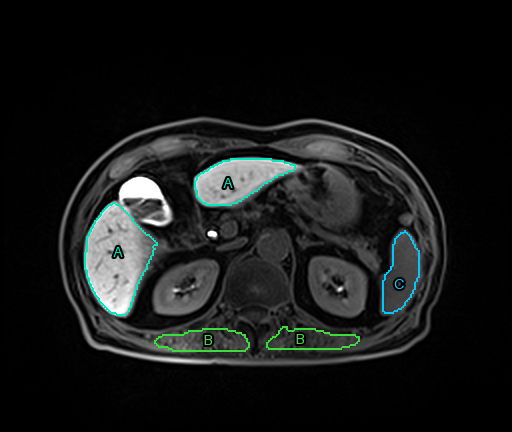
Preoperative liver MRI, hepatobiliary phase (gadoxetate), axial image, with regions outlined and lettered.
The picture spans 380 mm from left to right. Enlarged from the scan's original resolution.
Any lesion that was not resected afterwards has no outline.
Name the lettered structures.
A: liver
B: back muscle group (paraspinal)
C: spleen